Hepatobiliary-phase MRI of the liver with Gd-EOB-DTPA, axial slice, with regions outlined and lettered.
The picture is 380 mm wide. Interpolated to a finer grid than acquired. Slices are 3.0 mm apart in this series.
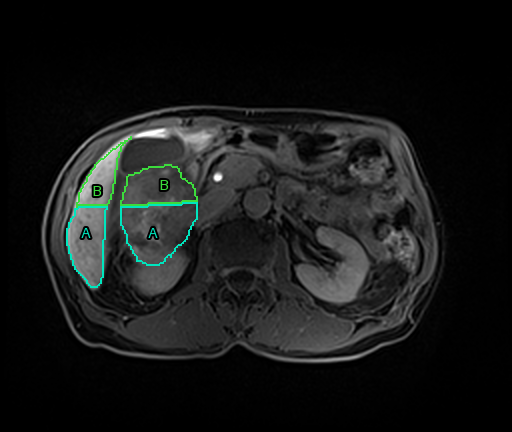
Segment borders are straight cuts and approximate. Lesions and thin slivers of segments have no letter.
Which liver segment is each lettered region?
A: S6
B: S5